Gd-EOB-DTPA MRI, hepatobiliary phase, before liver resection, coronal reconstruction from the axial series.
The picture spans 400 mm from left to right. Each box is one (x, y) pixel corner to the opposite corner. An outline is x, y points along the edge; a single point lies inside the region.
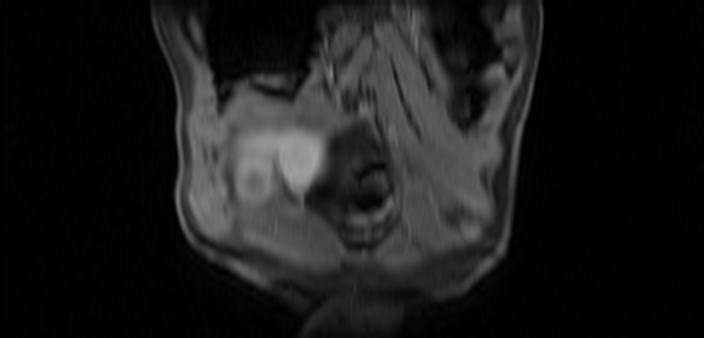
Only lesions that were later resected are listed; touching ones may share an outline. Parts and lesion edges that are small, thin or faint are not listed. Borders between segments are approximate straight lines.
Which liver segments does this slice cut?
Segments III and IV.
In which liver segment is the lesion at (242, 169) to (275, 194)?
Segment IV.
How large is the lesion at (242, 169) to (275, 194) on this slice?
About 21 mm.
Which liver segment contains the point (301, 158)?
Segment III.
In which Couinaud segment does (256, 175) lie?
Segment IV.